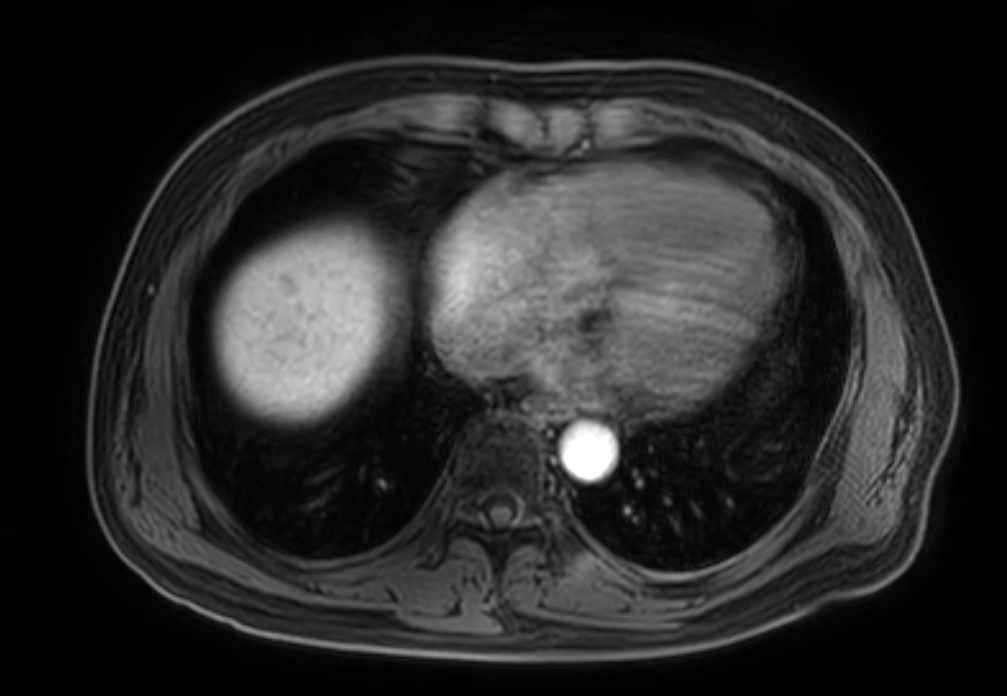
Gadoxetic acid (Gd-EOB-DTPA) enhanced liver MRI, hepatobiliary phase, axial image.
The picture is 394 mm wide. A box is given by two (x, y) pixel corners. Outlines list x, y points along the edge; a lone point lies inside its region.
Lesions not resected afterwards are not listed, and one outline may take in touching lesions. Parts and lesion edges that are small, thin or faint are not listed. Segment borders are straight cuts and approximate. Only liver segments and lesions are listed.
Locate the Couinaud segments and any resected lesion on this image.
Segment 4 is seen at outline (320, 223) (361, 223) (382, 237) (388, 258) (383, 326) (240, 265) (258, 250). Segment 8: outline (239, 266) (383, 327) (364, 383) (333, 412) (316, 420) (265, 418) (243, 407) (227, 389) (215, 366) (215, 307) (229, 275).